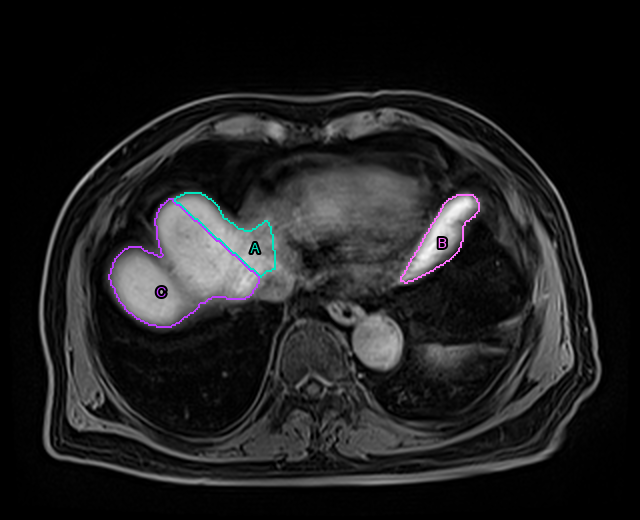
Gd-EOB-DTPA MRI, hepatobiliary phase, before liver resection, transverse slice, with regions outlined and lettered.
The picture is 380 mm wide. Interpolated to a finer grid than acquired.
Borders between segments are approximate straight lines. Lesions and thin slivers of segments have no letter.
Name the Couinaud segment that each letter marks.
A: segment IV
B: segment II
C: segment VIII